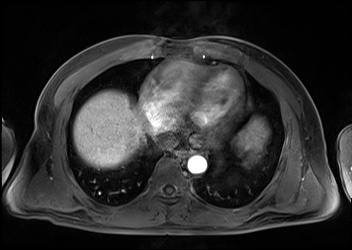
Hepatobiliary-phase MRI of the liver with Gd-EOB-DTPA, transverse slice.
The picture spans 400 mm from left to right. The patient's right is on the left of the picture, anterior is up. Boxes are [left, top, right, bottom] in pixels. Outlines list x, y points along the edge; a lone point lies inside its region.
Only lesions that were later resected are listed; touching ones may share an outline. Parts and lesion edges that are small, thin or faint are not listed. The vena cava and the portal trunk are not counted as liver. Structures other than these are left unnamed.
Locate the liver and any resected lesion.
Liver: [74, 91, 141, 166].
No resected lesion lies on this slice.